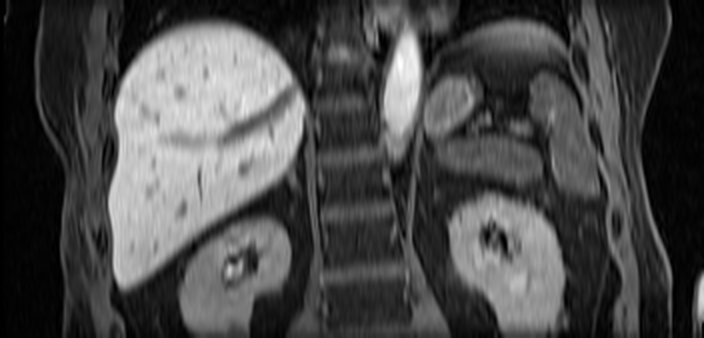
Liver MRI in the hepatobiliary phase after gadoxetic acid, coronal reformatted image.
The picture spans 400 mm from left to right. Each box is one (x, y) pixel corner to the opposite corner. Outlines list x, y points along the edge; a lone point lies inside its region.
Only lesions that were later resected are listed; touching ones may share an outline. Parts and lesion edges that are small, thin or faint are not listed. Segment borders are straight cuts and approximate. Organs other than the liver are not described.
Couinaud segment VI: outline 179,142 297,143 297,151 276,184 269,184 254,200 205,226 198,237 135,289 118,289 112,267 108,191 118,158 126,157 120,148. Couinaud segment VII occupies outline 177,26 242,26 271,48 295,80 303,107 299,141 131,136 262,114 250,99 212,93 210,85 220,80 204,64 218,56 215,47 158,41. Couinaud segment VIII occupies outline 149,42 206,42 217,54 203,64 219,80 209,85 211,93 250,100 261,114 203,120 182,131 129,133 178,137 178,142 118,142 114,112 120,80.
This slice passes through no resected lesion.